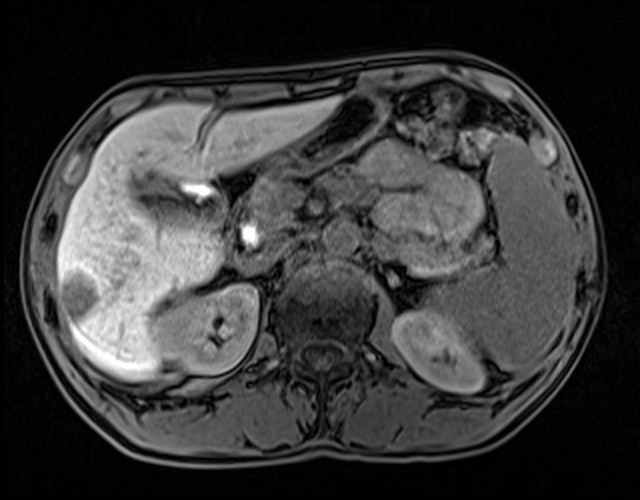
Liver MRI in the hepatobiliary phase after gadoxetic acid, transverse slice.
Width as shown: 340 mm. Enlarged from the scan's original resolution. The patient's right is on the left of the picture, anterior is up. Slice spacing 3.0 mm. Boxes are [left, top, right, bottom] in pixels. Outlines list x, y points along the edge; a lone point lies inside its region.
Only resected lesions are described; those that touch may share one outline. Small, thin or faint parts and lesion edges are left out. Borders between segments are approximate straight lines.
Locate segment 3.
Outline 336,94 341,94 343,99 299,137 235,169 217,173 204,171 202,150 208,132 224,112 311,102.
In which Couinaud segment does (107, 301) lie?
Segment 6.
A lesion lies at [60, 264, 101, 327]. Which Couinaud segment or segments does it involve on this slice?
Segment 6.
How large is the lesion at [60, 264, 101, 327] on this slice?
About 34 mm.
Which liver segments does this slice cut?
Segments 3, 4, 5 and 6.